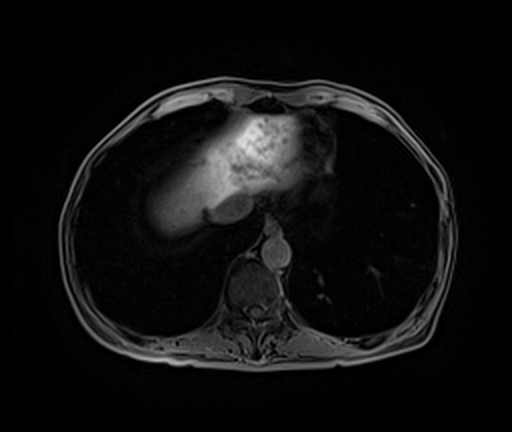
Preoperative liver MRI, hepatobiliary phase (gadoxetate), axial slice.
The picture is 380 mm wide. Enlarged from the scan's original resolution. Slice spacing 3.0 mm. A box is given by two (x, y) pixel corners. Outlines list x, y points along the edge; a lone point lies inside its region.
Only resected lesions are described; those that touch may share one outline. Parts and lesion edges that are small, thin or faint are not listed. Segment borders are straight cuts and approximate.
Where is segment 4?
Outline (202, 144) (205, 187) (219, 194) (219, 203) (213, 207) (206, 205) (197, 195) (194, 195) (177, 179) (174, 179) (174, 174) (188, 163) (188, 160).
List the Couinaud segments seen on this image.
Segments 2, 4 and 8.
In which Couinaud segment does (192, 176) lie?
Segment 4.
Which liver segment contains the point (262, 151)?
Segment 2.